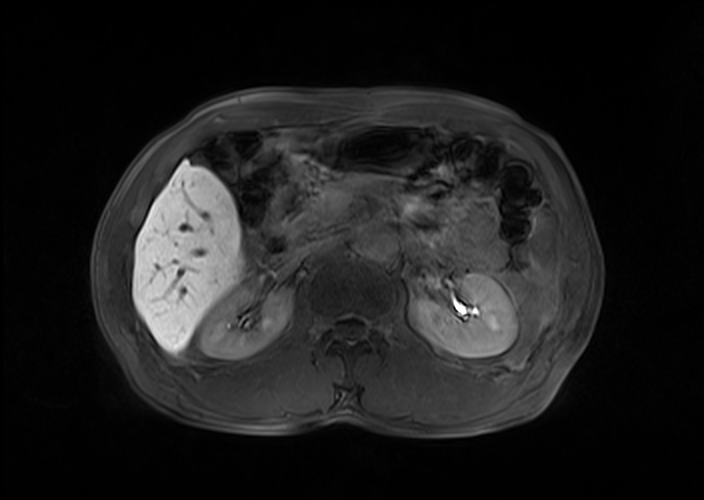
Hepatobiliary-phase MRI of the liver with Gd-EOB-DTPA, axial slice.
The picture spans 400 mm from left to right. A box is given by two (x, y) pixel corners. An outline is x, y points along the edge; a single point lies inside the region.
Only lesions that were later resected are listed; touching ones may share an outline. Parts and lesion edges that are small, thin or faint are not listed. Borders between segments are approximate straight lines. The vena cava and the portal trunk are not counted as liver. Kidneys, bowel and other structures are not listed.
{"liver": "(134, 160)-(241, 351)", "spleen": "(532, 212)-(553, 263)", "right paraspinal muscle group": "(287, 383)", "left paraspinal muscle group": "(352, 350)-(495, 419)"}